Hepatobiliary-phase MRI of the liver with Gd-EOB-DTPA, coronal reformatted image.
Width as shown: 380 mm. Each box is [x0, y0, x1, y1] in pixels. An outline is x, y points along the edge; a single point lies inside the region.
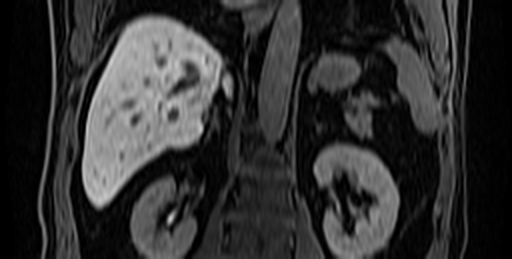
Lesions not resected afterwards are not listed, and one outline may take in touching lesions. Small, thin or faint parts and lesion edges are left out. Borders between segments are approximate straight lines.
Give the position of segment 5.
[82, 113, 203, 209].
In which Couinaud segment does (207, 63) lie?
Segment 7.
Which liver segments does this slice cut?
Segments 1, 5, 7 and 8.